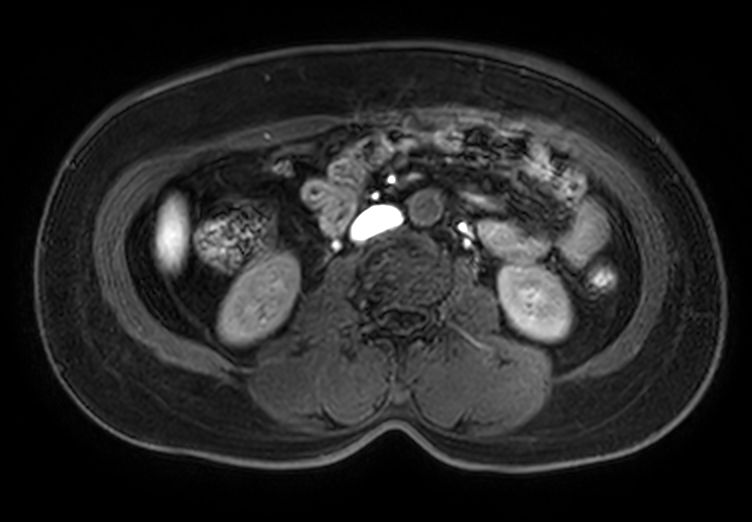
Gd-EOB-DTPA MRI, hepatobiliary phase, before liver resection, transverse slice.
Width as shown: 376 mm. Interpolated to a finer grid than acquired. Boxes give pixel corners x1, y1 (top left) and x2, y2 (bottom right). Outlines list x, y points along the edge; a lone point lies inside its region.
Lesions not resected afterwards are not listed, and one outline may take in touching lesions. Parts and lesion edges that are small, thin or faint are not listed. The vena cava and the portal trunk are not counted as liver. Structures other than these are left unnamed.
The liver is seen at x1=158 y1=200 x2=185 y2=265.
No lesion that was later resected is cut by this slice.